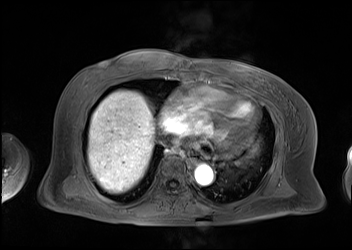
Preoperative liver MRI, hepatobiliary phase (gadoxetate): 8 axial slices through the liver, ordered from head to feet.
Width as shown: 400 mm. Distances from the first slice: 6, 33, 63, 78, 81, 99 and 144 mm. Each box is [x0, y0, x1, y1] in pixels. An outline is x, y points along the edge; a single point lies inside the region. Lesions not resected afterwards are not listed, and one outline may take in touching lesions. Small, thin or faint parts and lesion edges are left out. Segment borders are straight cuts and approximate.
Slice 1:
Shows segments 4, 7 and 8.
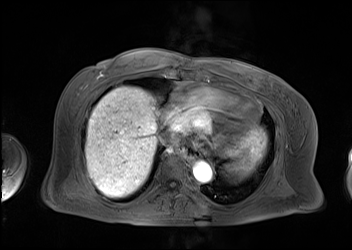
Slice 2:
Shows segments 2, 4, 7 and 8.
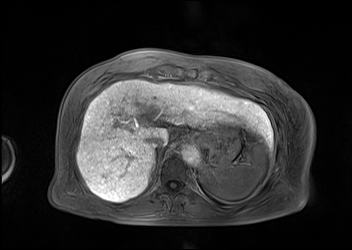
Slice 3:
Shows segments 1, 2, 4, 7 and 8.
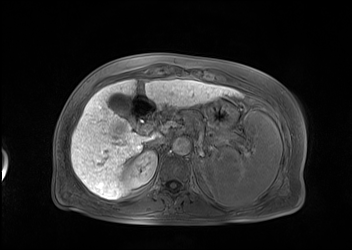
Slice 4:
Shows segments 3, 4, 5 and 6. Focal liver lesion at [111, 121, 127, 138], located in segment 5, measuring 21 mm on this slice, darker than the surrounding parenchyma.
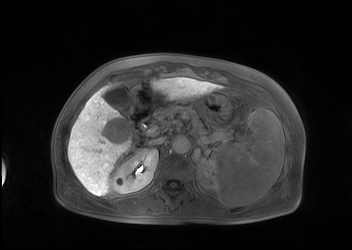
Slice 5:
Shows segments 3, 5 and 6. Focal liver lesion at [101, 117, 131, 144], lying in segment 5, longest diameter 36 mm here, hypointense to the surrounding liver.
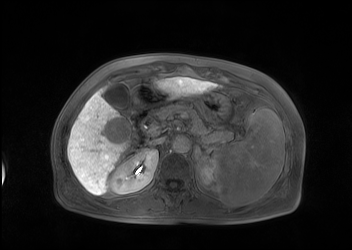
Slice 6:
Shows segments 3, 5 and 6. Focal liver lesion at [101, 117, 131, 143], located in segment 5, 36 mm across on this slice, hypointense relative to the liver.
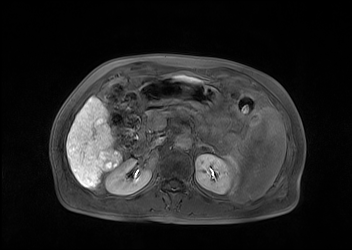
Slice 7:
Shows segments 3, 5 and 6.
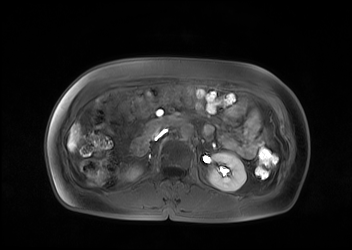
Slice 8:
Shows the liver.
Impression: focal liver lesion in segment 5, up to 36 mm across; later resected.